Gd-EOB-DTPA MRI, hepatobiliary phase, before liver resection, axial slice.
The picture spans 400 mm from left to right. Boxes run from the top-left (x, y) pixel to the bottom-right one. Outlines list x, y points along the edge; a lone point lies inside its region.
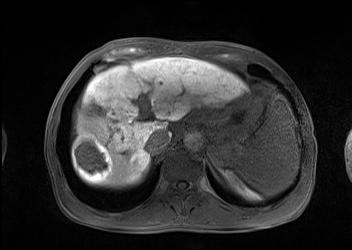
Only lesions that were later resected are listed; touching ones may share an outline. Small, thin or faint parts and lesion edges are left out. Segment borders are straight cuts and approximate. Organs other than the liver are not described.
Couinaud segment I: (151, 127). Couinaud segment III lies at (178, 85). Couinaud segment IV: (125, 92). Couinaud segment VII: (124, 169). Couinaud segment VIII: (97, 133). The liver lesion lies at (70, 133) to (112, 185), in Couinaud segments VII and VIII, measuring 64 mm on this slice.